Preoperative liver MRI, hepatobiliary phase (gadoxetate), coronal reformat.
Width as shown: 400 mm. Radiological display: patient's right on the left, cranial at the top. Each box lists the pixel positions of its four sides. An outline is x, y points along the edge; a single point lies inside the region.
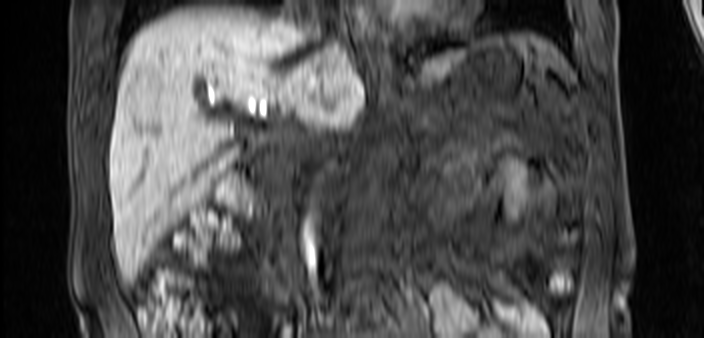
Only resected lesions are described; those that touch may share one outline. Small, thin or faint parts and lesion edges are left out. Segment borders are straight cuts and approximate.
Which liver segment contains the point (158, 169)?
Segment V.
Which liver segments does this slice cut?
Segments I, II, IV, V and VIII.
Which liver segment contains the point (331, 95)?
Segment I.
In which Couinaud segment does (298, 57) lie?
Segment IV.